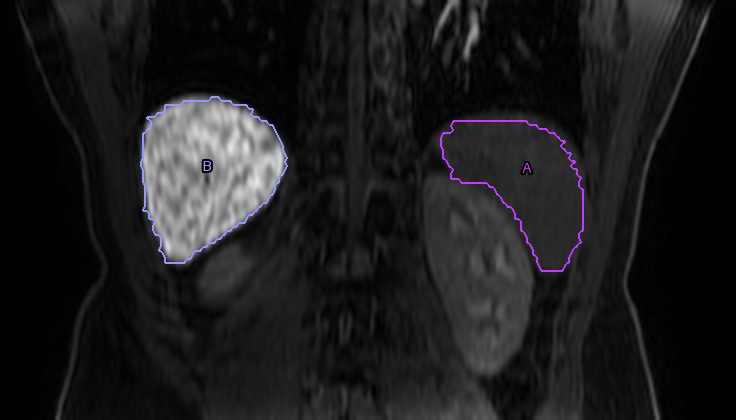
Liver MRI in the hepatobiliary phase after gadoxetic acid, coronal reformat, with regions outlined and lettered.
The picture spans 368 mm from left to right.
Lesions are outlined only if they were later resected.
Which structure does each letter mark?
A: spleen
B: liver